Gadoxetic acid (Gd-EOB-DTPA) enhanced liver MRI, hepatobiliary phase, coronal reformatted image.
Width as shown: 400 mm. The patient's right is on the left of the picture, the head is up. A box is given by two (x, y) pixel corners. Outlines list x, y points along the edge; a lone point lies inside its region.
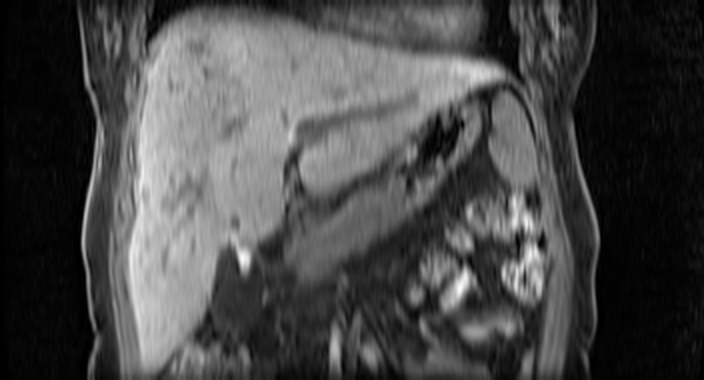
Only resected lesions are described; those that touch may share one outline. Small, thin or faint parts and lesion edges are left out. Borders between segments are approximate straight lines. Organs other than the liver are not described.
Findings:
- Segment II: outline (328, 37) (379, 53) (476, 58) (494, 63) (501, 77) (442, 105) (386, 158) (306, 157) (309, 148) (330, 143) (336, 135) (326, 125) (334, 98)
- Segment III: outline (299, 158) (384, 158) (385, 162) (380, 168) (359, 173) (346, 189) (333, 189) (330, 194) (311, 194) (300, 178)
- Segment IV: outline (248, 11) (269, 11) (296, 21) (313, 37) (327, 37) (333, 98) (325, 125) (301, 131) (289, 143) (283, 225) (252, 247) (233, 247) (238, 154) (230, 151) (232, 117) (252, 77)
- Segment V: outline (140, 164) (233, 164) (235, 170) (231, 231) (217, 259) (213, 304) (195, 331) (179, 339) (153, 379) (144, 379) (150, 370) (142, 368) (126, 283)
- Segment VIII: outline (195, 5) (238, 5) (247, 11) (251, 77) (245, 98) (233, 106) (231, 117) (229, 151) (237, 154) (237, 162) (139, 163) (136, 154) (140, 143) (134, 125) (138, 106) (134, 101) (140, 69) (154, 61) (152, 43) (162, 27)
- Hepatic lesion 1: outline (144, 238) (153, 238) (153, 241) (151, 244) (153, 249) (152, 252) (143, 252) (142, 251) (140, 244) (144, 241); lying in segment V; 10 mm across on this slice
- Hepatic lesion 2: outline (187, 42) (200, 42) (201, 46) (203, 48) (203, 56) (202, 57) (197, 57) (194, 52) (191, 52) (190, 48) (188, 46) (186, 46); located in segment VIII; longest diameter 12 mm here; darker than the surrounding parenchyma